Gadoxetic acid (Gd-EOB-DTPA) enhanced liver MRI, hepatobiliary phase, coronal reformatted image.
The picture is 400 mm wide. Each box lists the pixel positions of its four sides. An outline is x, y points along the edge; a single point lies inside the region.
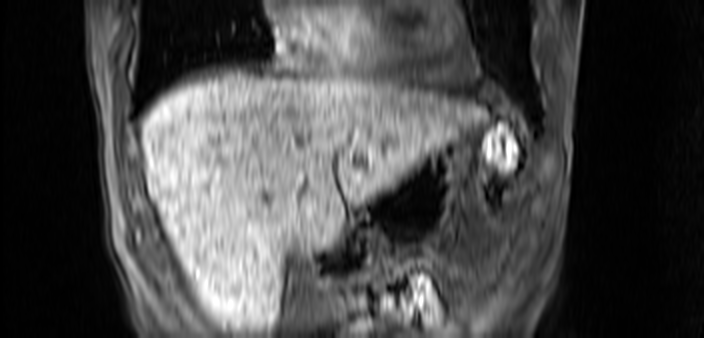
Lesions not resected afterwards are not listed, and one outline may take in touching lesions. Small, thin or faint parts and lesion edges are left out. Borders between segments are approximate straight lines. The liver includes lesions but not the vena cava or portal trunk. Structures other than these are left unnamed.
The liver occupies outline (245, 79) (411, 85) (489, 117) (448, 152) (413, 163) (408, 179) (368, 205) (353, 210) (344, 200) (343, 236) (331, 237) (335, 246) (327, 252) (285, 252) (279, 326) (269, 337) (230, 337) (198, 310) (206, 302) (186, 283) (150, 199) (140, 135) (154, 101) (178, 85).
No resected lesion lies on this slice.